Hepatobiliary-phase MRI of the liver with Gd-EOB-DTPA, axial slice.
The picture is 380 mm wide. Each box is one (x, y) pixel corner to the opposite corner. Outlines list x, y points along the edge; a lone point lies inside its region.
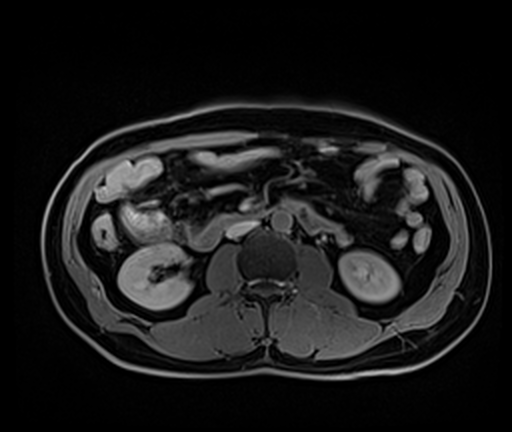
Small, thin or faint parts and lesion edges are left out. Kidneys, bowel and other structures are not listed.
The right paraspinal muscle group (erector spinae) lies at outline 234,298 239,298 239,303 244,308 257,310 263,318 263,333 254,337 243,349 215,359 186,359 164,349 150,333 152,326 185,324 211,316. The left paraspinal muscle group (erector spinae) is seen at outline 298,294 302,300 341,316 352,324 371,320 383,329 369,347 343,357 318,359 314,357 320,351 317,347 307,357 280,351 278,338 272,331 272,320 282,308 293,304.